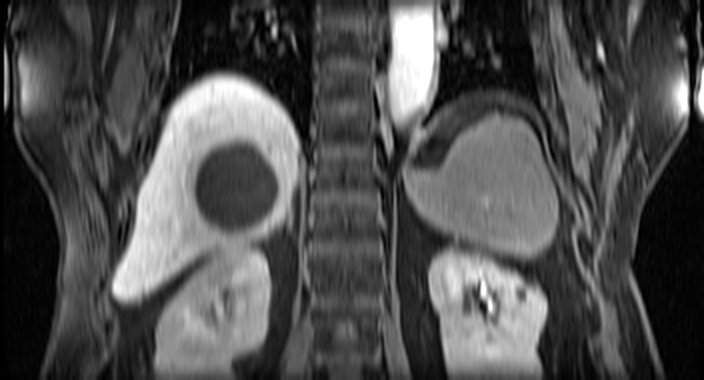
Gadoxetic acid (Gd-EOB-DTPA) enhanced liver MRI, hepatobiliary phase, coronal reconstruction from the axial series.
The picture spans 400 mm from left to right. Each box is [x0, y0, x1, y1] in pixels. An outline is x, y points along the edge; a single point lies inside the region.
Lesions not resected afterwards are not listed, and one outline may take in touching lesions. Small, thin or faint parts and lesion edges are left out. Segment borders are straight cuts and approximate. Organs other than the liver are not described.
Segment 6 is seen at (174, 224). Segment 7 lies at (227, 131).